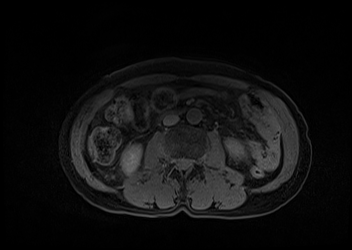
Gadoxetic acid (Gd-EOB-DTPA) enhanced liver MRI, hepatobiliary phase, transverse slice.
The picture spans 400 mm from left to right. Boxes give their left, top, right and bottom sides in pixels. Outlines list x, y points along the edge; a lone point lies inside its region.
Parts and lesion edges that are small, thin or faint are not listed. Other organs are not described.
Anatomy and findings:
- Right paraspinal muscle group (erector spinae): outline (156, 176) (160, 177) (162, 182) (166, 180) (176, 182) (177, 190) (171, 204) (158, 207) (153, 201) (150, 208) (144, 208) (132, 204) (126, 198) (124, 194) (126, 189) (139, 186)
- Left paraspinal muscle group (erector spinae): outline (205, 173) (209, 173) (222, 180) (230, 187) (241, 189) (244, 193) (243, 200) (238, 205) (230, 208) (216, 207) (216, 203) (213, 200) (204, 208) (194, 206) (189, 193) (188, 184) (194, 181) (204, 181)